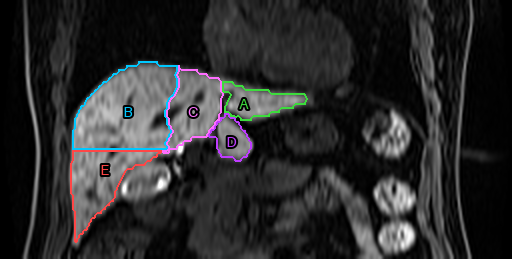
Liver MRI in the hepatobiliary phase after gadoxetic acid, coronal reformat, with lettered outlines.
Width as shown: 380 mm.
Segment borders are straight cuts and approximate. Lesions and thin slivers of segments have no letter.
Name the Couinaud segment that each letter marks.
A: segment II
B: segment VIII
C: segment IV
D: segment I
E: segment V